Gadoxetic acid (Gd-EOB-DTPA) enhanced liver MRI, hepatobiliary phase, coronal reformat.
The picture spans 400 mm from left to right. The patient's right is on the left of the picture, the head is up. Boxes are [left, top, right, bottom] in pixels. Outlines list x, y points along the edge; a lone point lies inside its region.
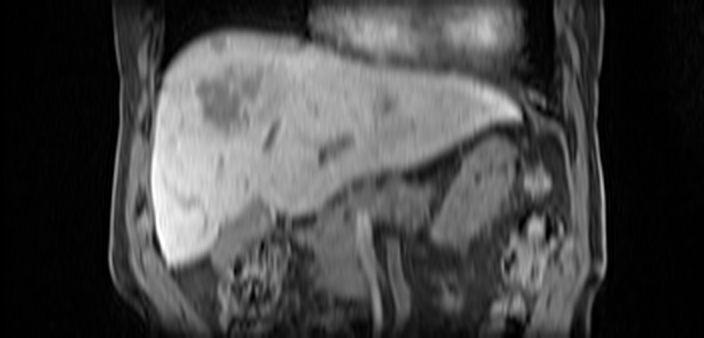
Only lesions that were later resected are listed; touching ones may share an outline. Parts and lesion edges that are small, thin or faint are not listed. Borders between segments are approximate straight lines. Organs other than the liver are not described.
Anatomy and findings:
- S2: (400, 107)
- S3: (356, 158)
- S4: (320, 94)
- S5: (193, 193)
- S8: (221, 95)
- Liver lesion: [194, 74, 257, 130] and [210, 37, 227, 57]; located in S8; longest diameter 38 mm here (largest piece)